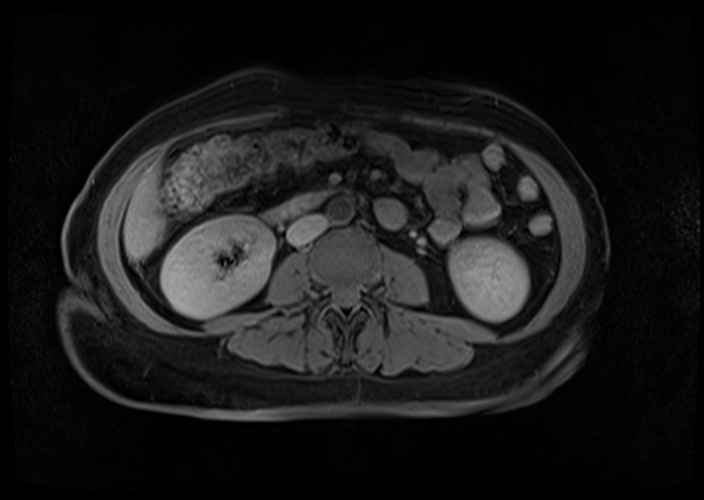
Liver MRI in the hepatobiliary phase after gadoxetic acid, axial image.
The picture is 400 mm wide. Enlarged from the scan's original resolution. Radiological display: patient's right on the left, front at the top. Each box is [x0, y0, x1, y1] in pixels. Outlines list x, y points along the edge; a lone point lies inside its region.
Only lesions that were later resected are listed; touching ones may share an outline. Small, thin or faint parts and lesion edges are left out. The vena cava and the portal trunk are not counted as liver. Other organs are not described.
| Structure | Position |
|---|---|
| liver | outline 150,178 157,180 159,207 167,218 167,233 149,255 132,259 126,249 126,214 |
| right back muscle group (paraspinal) | outline 296,316 301,316 302,334 316,326 325,328 329,334 331,355 327,365 317,371 294,371 285,363 266,365 255,359 242,359 228,349 230,338 236,334 257,330 276,318 289,320 |
| left back muscle group (paraspinal) | outline 390,314 463,344 469,350 469,357 463,363 447,369 406,367 397,373 384,375 384,366 380,363 373,371 366,371 356,357 358,336 366,326 372,324 379,326 385,336 388,333 |